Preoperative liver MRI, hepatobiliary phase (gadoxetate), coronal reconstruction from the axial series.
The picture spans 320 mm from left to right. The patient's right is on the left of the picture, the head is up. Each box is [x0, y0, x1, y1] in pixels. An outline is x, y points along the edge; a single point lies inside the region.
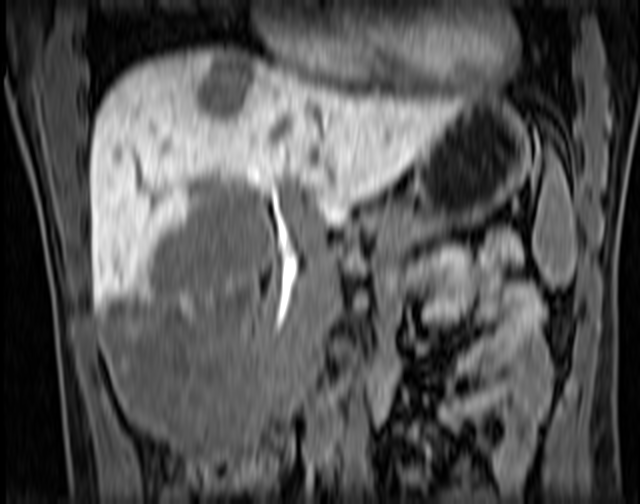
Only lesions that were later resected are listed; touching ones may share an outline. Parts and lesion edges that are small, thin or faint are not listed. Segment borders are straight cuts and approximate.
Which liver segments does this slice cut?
Couinaud segments I, II, III, IV, V and VIII.
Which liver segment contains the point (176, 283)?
Couinaud segment V.
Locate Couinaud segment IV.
Outline 281,77 294,77 297,84 306,84 309,91 323,92 321,152 315,153 312,160 303,160 297,174 280,173.
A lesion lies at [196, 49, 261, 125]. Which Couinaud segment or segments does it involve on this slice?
Couinaud segment VIII.
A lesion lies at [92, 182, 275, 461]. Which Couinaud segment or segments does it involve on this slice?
Couinaud segment V.
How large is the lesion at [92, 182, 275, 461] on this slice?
About 143 mm.